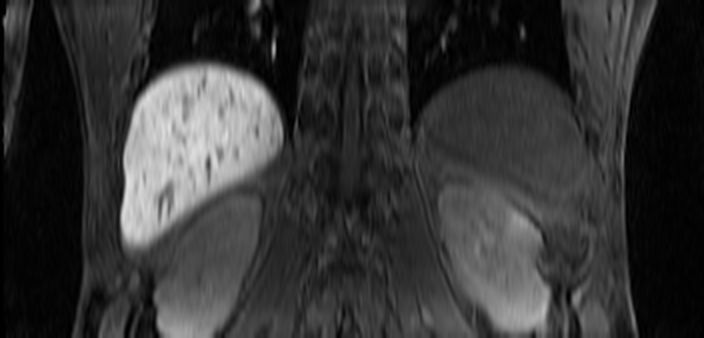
Hepatobiliary-phase MRI of the liver with Gd-EOB-DTPA, coronal reformatted image.
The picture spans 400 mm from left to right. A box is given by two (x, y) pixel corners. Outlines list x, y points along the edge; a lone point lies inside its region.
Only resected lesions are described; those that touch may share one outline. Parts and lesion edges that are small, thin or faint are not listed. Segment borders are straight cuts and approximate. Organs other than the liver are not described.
Couinaud segment VI lies at (154, 199). Couinaud segment VII lies at (203, 115).
This slice passes through no resected lesion.